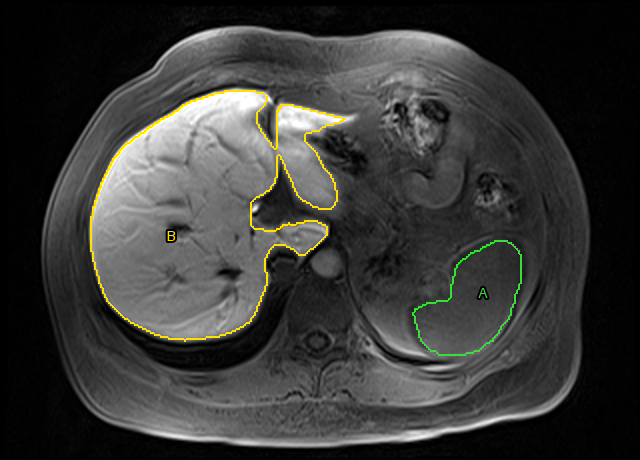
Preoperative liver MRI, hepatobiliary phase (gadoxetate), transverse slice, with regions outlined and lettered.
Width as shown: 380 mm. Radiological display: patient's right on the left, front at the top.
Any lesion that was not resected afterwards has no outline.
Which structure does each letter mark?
A: spleen
B: liver